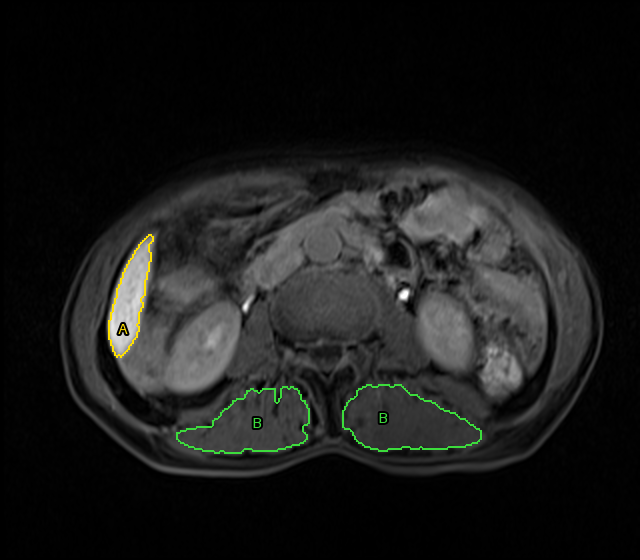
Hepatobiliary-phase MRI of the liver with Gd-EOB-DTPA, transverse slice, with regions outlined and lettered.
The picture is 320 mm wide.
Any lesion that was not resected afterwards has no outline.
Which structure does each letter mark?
A: liver
B: paraspinal musculature